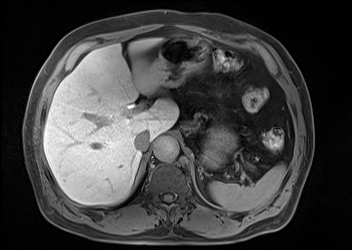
Preoperative liver MRI, hepatobiliary phase (gadoxetate), transverse slice.
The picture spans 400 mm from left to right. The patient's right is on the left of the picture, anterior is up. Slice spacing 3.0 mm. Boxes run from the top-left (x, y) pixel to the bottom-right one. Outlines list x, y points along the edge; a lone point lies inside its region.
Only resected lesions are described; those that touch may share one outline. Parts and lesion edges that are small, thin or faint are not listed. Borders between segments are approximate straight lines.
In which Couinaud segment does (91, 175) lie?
Segment VII.
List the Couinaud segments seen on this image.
Segments I, III, IV, VII and VIII.
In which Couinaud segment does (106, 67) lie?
Segment IV.
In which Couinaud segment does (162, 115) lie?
Segment I.